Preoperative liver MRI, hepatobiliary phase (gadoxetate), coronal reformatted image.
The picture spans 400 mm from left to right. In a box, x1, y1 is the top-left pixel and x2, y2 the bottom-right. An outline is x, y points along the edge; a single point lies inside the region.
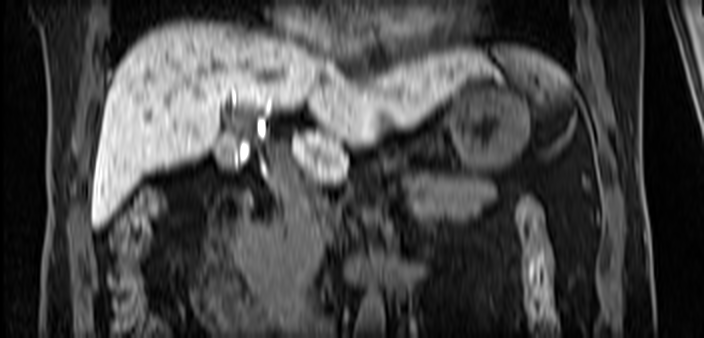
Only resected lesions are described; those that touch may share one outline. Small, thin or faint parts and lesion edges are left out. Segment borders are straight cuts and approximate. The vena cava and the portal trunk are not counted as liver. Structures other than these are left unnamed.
{"liver": "outline 171,21 228,21 239,32 272,32 322,53 353,85 439,53 484,53 495,72 461,78 461,88 439,99 418,126 379,126 370,147 344,142 342,184 319,184 294,162 292,133 324,130 304,105 221,110 203,157 141,173 113,215 93,226 94,165 112,75 139,37"}
No resected lesion lies on this slice.